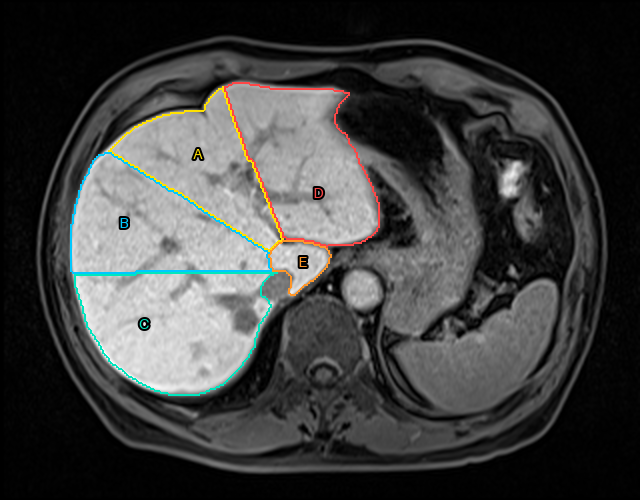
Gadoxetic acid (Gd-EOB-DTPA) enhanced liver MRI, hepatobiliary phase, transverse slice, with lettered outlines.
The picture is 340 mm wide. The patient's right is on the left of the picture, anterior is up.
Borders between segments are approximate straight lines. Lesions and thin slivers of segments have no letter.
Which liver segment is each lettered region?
A: segment 4
B: segment 8
C: segment 7
D: segment 2
E: segment 1